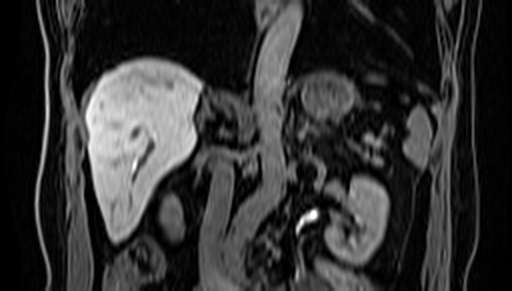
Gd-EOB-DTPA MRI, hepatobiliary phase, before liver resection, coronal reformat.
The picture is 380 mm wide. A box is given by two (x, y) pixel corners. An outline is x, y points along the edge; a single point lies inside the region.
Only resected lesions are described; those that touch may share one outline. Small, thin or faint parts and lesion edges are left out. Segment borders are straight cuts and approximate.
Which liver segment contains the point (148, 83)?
Segment VII.
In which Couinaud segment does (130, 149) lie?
Segment VI.
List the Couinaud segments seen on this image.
Segments VI and VII.